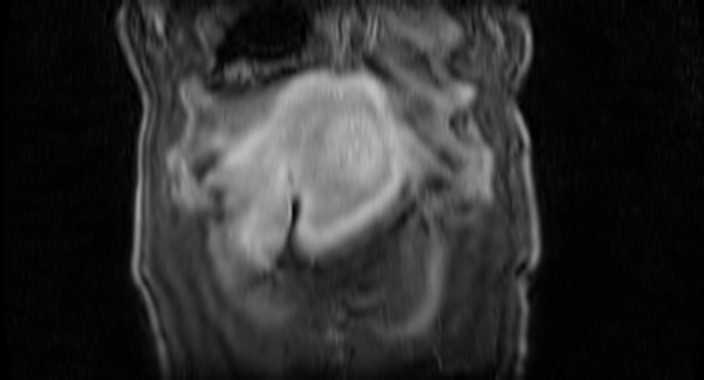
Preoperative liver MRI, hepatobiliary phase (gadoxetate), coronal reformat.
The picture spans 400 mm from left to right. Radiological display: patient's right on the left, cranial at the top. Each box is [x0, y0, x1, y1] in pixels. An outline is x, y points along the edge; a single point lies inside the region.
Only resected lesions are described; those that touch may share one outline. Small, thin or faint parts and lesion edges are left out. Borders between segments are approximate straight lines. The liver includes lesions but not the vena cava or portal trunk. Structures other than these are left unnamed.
The liver occupies [210, 74, 441, 273].
This slice passes through no resected lesion.